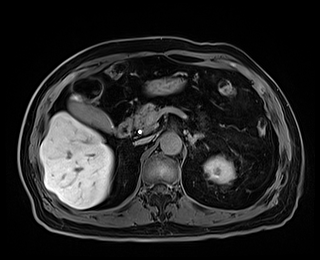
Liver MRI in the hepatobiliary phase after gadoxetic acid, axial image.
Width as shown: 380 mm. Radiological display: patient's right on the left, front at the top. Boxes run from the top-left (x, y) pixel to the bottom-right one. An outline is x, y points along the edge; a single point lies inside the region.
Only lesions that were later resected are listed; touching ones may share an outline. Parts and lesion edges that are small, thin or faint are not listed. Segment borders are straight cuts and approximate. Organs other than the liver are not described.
S5: outline 59,111 66,112 82,124 98,132 111,149 112,157 42,158 40,156 40,146 48,131 51,117. S6 occupies outline 73,158 112,158 111,185 107,196 101,202 86,209 79,209 69,206 55,193 49,190 44,183 44,166 41,163 42,159.
No resected lesion lies on this slice.